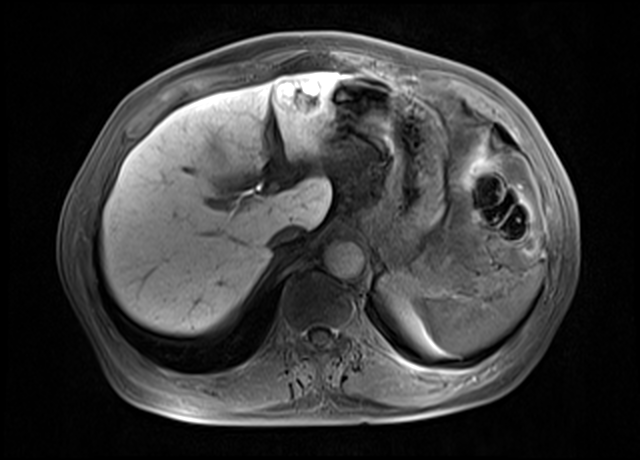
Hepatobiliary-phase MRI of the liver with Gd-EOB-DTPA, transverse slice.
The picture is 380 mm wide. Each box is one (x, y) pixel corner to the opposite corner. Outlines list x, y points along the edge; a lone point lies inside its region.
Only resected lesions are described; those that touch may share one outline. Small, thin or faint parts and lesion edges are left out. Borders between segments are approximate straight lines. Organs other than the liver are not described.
Findings:
- S1: (268, 176) to (331, 229)
- S3: (270, 74) to (335, 155)
- S4: outline 254,86 269,86 269,105 261,132 263,165 237,179 220,173 160,125 170,114 192,102
- S7: (104, 232) to (269, 331)
- S8: outline 158,126 227,178 221,195 213,200 216,208 259,202 269,206 279,229 271,235 235,231 191,235 106,233 104,212 120,170 130,152
- Hepatic lesion: (276, 76) to (321, 115); lying in S3; longest diameter 30 mm here